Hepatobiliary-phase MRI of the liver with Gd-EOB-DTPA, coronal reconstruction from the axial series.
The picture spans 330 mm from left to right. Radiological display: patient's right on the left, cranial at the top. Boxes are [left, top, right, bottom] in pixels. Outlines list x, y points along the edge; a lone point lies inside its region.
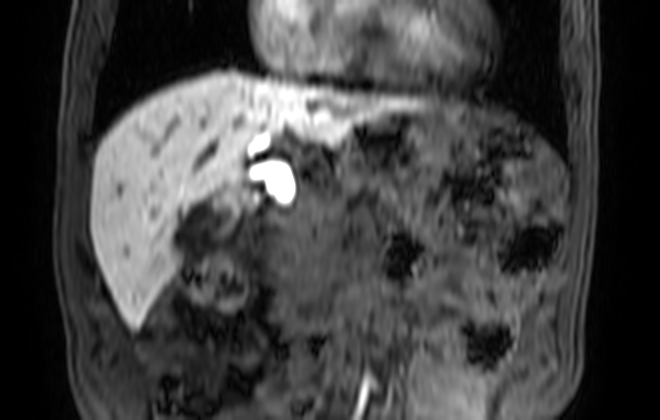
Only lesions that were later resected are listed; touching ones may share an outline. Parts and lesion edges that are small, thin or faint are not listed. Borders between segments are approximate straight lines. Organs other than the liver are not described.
Segment II (left lateral section, superior) lies at outline 262,80 332,88 335,92 424,96 431,106 426,111 387,111 374,119 365,119 334,143 305,139 294,131 273,135 266,143 262,134. Segment IV (left medial section) lies at outline 210,72 236,72 251,80 261,80 261,134 265,143 245,157 239,182 218,191 210,191 206,182 210,174 208,137 212,126 208,102 212,94. Segment V (right anterior section, inferior) occupies outline 94,180 205,180 209,185 209,194 191,203 177,217 171,246 179,262 153,297 138,327 126,322 98,262 90,226. Segment VIII (right anterior section, superior) occupies outline 207,72 211,77 207,101 211,126 206,179 94,179 94,161 104,137 131,108 171,84.
No lesion that was later resected is cut by this slice.